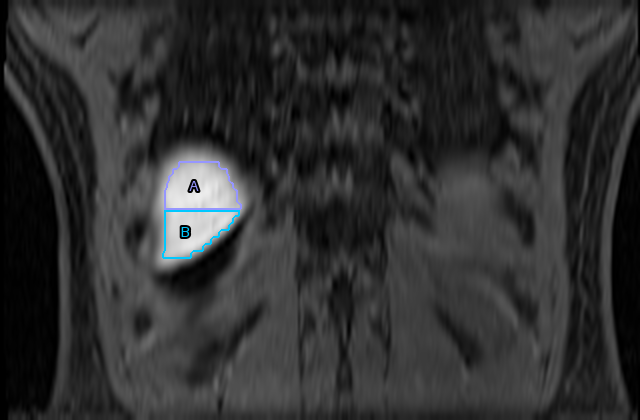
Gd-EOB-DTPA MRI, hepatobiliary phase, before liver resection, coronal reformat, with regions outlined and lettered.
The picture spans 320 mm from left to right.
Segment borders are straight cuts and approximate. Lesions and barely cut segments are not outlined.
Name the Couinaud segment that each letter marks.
A: segment 7
B: segment 6